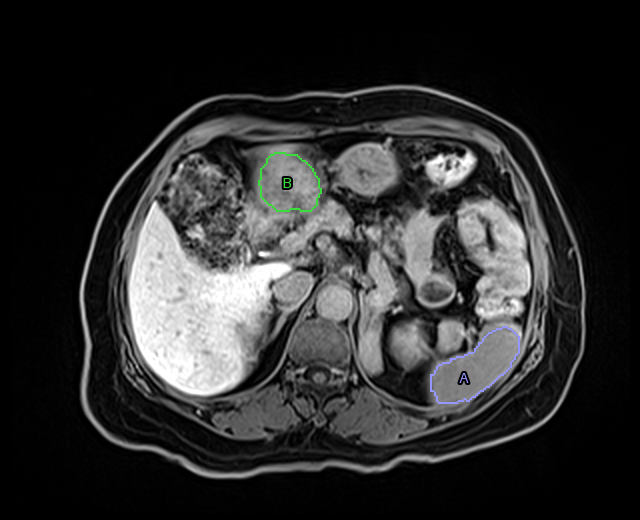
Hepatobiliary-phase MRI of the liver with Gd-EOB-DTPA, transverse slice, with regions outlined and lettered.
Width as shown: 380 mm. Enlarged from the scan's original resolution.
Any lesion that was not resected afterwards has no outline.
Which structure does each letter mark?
A: spleen
B: liver lesion (later resected)